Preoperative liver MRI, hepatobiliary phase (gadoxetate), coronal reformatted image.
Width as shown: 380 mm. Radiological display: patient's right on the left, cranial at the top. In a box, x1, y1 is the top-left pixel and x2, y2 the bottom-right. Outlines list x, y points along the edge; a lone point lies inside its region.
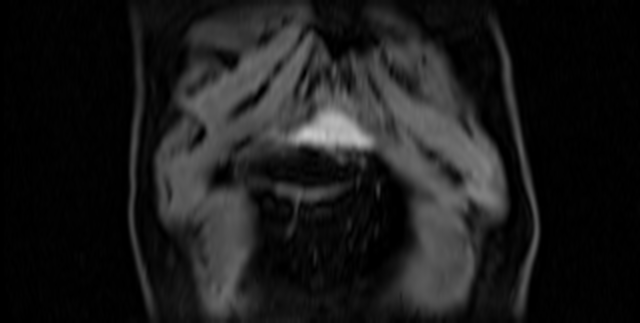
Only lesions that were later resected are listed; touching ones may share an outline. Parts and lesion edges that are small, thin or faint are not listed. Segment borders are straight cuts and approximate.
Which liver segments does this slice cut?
Segment III.
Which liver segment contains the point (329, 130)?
Segment III (left lateral section, inferior).